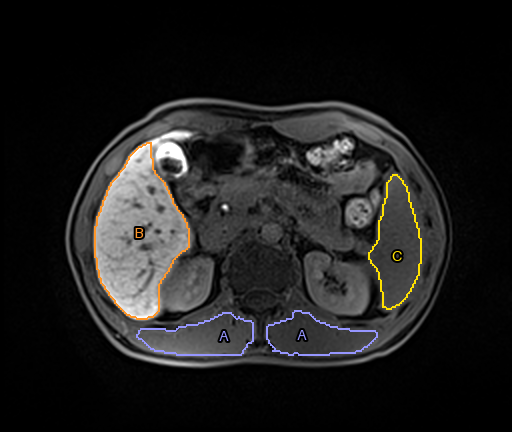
Gadoxetic acid (Gd-EOB-DTPA) enhanced liver MRI, hepatobiliary phase, transverse slice, with lettered outlines.
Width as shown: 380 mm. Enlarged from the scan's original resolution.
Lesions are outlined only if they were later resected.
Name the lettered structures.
A: paraspinal musculature
B: liver
C: spleen